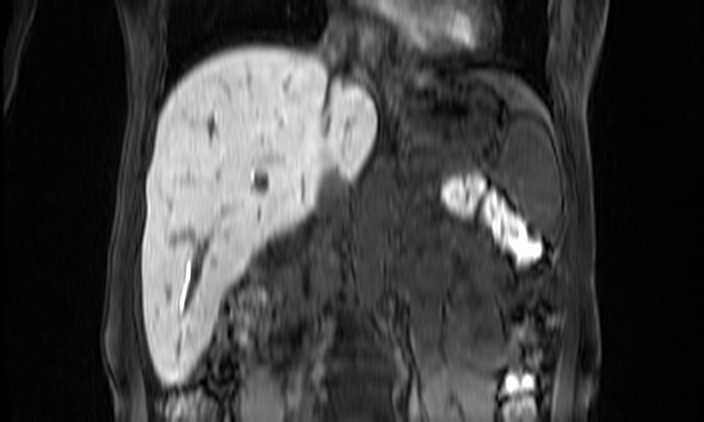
Hepatobiliary-phase MRI of the liver with Gd-EOB-DTPA, coronal reformat.
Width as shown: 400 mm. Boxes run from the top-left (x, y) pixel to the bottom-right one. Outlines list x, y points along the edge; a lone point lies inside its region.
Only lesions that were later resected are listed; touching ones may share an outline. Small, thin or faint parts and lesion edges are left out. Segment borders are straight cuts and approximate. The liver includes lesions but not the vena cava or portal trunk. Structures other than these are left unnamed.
{"liver": "outline 243,42 278,42 320,58 327,69 322,115 332,80 358,79 375,106 375,135 352,184 337,189 340,180 327,178 319,204 292,231 269,236 257,249 241,278 221,296 207,346 185,383 161,384 150,357 142,299 146,186 158,122 164,101 188,69", "spleen": "outline 519,116 530,116 537,122 551,149 549,156 553,159 559,196 559,214 552,226 541,226 539,221 533,221 518,199 520,186 508,156 508,133"}
No resected lesion lies on this slice.